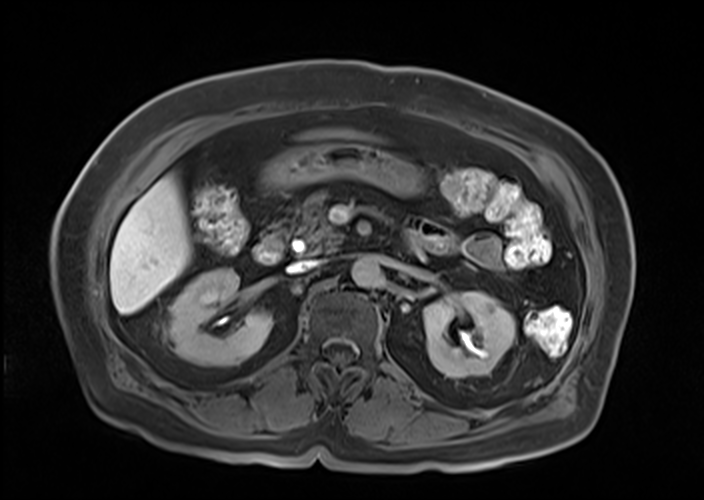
Gd-EOB-DTPA MRI, hepatobiliary phase, before liver resection, transverse slice.
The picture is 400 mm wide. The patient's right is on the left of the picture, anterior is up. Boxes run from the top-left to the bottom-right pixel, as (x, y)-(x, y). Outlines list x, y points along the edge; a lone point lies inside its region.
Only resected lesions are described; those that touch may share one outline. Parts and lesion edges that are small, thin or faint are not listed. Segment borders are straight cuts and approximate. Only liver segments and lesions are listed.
Segment V occupies (112, 170)-(191, 259). Segment VI occupies (110, 260)-(187, 313).